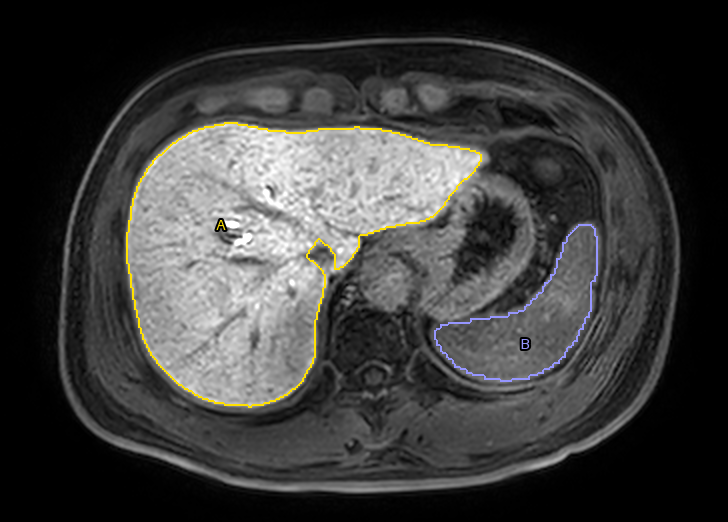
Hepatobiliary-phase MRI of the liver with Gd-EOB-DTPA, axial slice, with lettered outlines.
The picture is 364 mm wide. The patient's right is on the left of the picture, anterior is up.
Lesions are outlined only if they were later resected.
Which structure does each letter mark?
A: liver
B: spleen